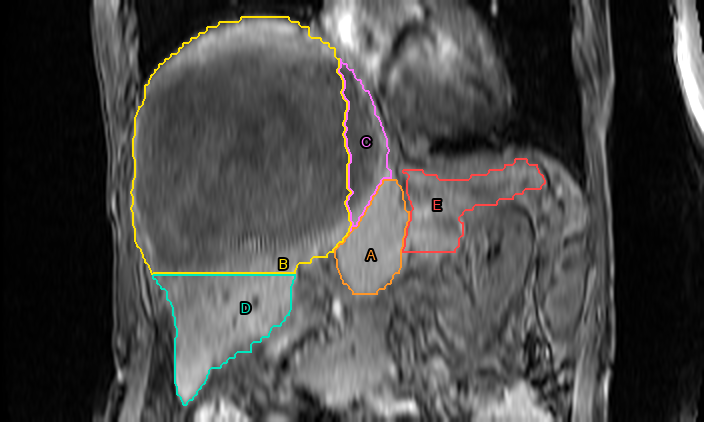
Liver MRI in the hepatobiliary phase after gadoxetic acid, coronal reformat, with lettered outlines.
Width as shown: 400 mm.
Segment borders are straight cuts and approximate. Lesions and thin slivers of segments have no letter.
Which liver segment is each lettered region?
A: S1
B: S8
C: S4
D: S5
E: S2